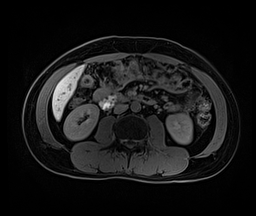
Preoperative liver MRI, hepatobiliary phase (gadoxetate), axial image.
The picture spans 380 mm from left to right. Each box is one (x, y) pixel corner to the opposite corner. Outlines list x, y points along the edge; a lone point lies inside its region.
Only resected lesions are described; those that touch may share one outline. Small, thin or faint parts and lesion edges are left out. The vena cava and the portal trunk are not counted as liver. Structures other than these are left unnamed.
The liver occupies outline 79,66 83,66 83,69 76,81 76,85 72,93 67,99 62,109 59,119 57,119 54,115 52,106 54,91 58,83 66,75. Right paraspinal muscle group: (70, 150) to (124, 172). The left paraspinal muscle group lies at (132, 152) to (187, 174).
No resected lesion lies on this slice.